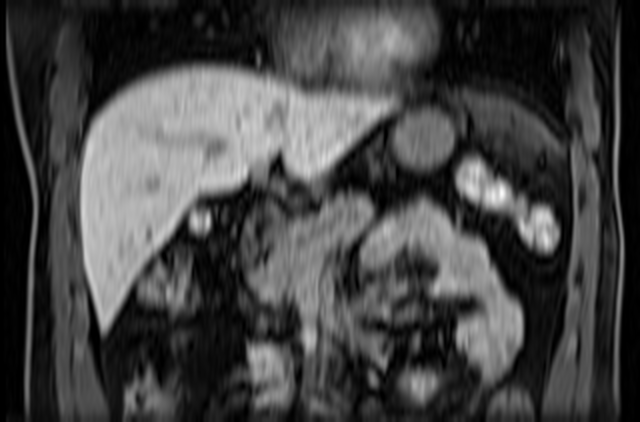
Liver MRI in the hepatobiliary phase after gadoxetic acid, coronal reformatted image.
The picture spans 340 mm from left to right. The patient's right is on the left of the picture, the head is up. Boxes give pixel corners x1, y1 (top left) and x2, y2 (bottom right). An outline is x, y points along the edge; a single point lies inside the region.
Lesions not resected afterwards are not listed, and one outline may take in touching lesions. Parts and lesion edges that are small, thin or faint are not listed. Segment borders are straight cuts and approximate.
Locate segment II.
Outline 297,92 338,92 341,99 392,99 393,103 390,111 383,111 360,137 345,146 341,156 333,159 330,170 293,171 284,163 282,152 296,117.
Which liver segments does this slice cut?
Segments II, IV, V and VIII.
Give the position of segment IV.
Outline 222,66 232,66 235,73 250,73 253,79 270,79 273,86 288,86 297,100 283,150 269,157 266,164 251,164 247,176 232,190 218,190 220,133 224,130 222,120 226,110.
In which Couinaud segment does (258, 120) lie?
Segment IV.
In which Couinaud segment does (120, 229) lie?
Segment V.